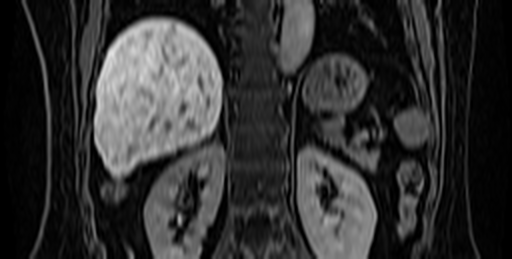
Liver MRI in the hepatobiliary phase after gadoxetic acid, coronal reformat.
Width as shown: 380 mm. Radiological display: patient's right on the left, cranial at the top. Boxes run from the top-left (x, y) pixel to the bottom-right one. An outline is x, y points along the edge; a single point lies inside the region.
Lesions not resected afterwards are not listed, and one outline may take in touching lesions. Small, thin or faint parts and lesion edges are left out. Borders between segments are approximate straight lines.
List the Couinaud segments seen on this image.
S5, S6, S7 and S8.
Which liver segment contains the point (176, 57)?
S7.
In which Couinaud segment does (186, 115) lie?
S6.
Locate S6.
Outline 144,89 221,89 219,116 206,137 202,137 194,145 180,145 175,149 173,145 166,144 166,138 162,136 164,130 156,120 154,110 150,108 152,102 144,95.